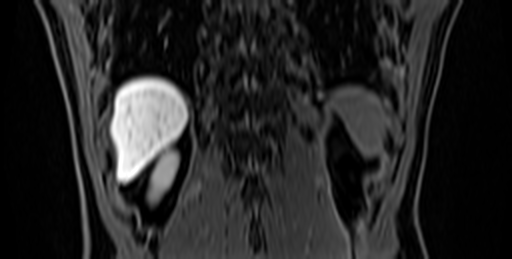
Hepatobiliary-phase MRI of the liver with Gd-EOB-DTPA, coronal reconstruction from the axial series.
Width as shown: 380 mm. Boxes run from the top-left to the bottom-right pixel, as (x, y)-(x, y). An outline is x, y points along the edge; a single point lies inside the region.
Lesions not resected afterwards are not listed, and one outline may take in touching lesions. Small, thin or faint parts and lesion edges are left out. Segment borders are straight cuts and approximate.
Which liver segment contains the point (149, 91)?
Segment VII.
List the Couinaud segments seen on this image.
Segments VI and VII.
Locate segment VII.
(116, 77)-(183, 104).
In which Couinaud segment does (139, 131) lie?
Segment VI.